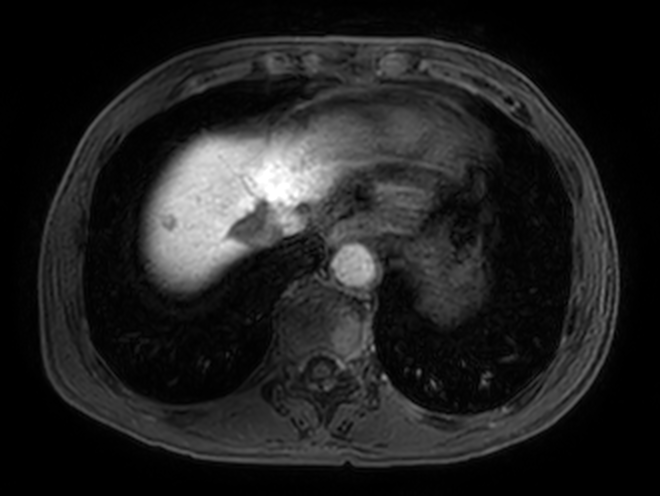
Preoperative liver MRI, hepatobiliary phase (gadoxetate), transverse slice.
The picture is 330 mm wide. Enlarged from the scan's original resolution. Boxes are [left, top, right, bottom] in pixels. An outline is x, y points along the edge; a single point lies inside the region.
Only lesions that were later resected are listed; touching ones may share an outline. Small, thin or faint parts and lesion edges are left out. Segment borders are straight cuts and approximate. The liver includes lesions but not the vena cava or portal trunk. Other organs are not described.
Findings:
- Liver: outline 204,138 268,144 317,138 331,150 337,175 323,195 283,208 303,218 303,227 295,233 284,231 279,207 256,201 229,228 227,237 239,244 239,251 203,283 176,287 164,283 152,267 146,249 148,212 174,162
- Liver lesion: outline 166,216 171,216 175,220 175,225 171,229 166,229 162,225 162,220; located in S8; measuring 7 mm on this slice; hypointense to the surrounding liver